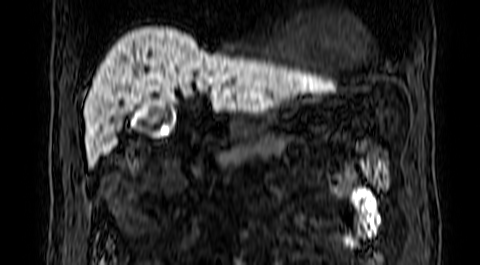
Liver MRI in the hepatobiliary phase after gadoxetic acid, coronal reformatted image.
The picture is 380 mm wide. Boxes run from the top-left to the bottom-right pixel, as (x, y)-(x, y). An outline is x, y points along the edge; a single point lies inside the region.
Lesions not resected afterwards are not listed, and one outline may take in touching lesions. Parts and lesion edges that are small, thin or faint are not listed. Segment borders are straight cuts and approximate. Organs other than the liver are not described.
Segment II occupies outline (207, 53) (221, 58) (255, 58) (256, 61) (269, 61) (280, 63) (281, 66) (303, 68) (304, 71) (315, 73) (316, 76) (328, 78) (333, 87) (332, 90) (204, 90). Segment III is seen at outline (204, 91) (326, 92) (302, 92) (301, 95) (288, 97) (287, 100) (278, 102) (274, 108) (261, 110) (260, 113) (226, 113) (225, 110) (215, 110) (212, 93). Segment IV is seen at outline (156, 28) (179, 30) (189, 35) (206, 53) (203, 92) (193, 92) (192, 95) (177, 92) (173, 102) (156, 97) (154, 81) (158, 72) (156, 50) (159, 32). Segment V occupies outline (88, 96) (155, 96) (138, 102) (127, 111) (115, 134) (115, 143) (106, 153) (98, 156) (93, 166) (89, 166) (85, 145) (84, 109). Segment VIII occupies outline (137, 28) (158, 30) (155, 50) (157, 72) (154, 73) (156, 77) (153, 81) (156, 95) (89, 95) (96, 73) (110, 50) (123, 35).
This slice passes through no resected lesion.